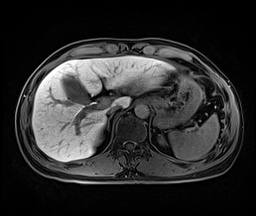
Preoperative liver MRI, hepatobiliary phase (gadoxetate), transverse slice.
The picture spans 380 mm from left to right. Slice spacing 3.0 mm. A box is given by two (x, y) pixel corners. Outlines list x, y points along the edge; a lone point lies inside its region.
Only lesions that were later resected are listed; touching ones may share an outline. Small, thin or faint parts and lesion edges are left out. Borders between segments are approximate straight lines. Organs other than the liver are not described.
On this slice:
- S1: (111, 96)-(130, 107)
- S3: (91, 56)-(171, 88)
- S4: outline (83, 59) (90, 59) (100, 76) (99, 80) (101, 83) (101, 88) (96, 93) (89, 92) (81, 81) (73, 74) (68, 74) (63, 77) (61, 80) (59, 80) (50, 73) (56, 67) (67, 61)
- S5: outline (48, 74) (50, 74) (60, 81) (67, 101) (71, 104) (79, 104) (82, 106) (82, 108) (75, 116) (74, 123) (35, 134) (32, 124) (35, 95) (39, 85) and outline (102, 110) (106, 110) (106, 111) (104, 114) (81, 121) (83, 119) (84, 119) (86, 117) (86, 116) (88, 113) (90, 113) (91, 112) (93, 112) (94, 111) (101, 111)
- S6: outline (103, 115) (105, 115) (105, 121) (93, 142) (93, 152) (86, 157) (72, 159) (67, 161) (58, 160) (45, 153) (37, 144) (35, 135) (73, 124) (75, 124) (77, 126) (80, 122)